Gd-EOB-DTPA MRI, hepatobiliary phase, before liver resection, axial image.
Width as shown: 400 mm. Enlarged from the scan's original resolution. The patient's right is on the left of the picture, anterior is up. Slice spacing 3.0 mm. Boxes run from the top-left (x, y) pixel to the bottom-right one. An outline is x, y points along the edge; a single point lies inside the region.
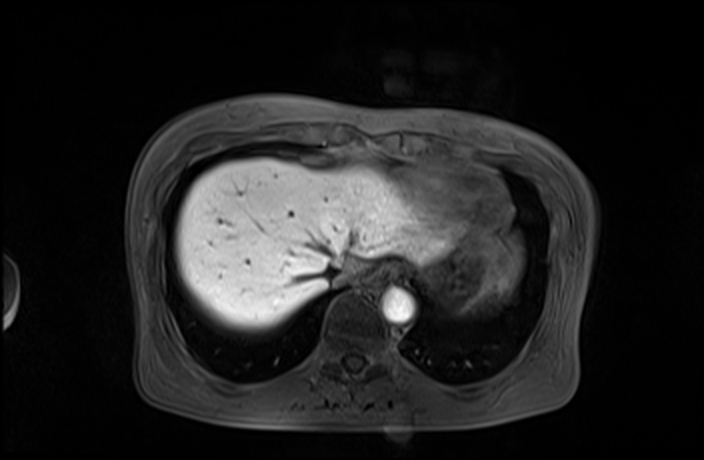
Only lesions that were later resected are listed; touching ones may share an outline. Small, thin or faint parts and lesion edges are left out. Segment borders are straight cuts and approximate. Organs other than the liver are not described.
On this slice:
- Segment I: outline 334,256 349,256 359,264 359,271 354,273 347,281 344,281 339,285 332,285 332,282 342,273 341,269 338,269 332,265 332,258
- Segment II: outline 356,170 373,172 389,182 428,228 441,230 449,236 451,247 447,255 420,265 395,253 371,259 342,253 336,174
- Segment IV: outline 260,156 335,174 341,253 324,249 220,167 232,160
- Segment VII: outline 182,276 321,276 325,287 273,327 263,331 240,331 214,321 196,303
- Segment VIII: outline 218,166 331,254 319,275 182,275 176,255 178,218 196,180